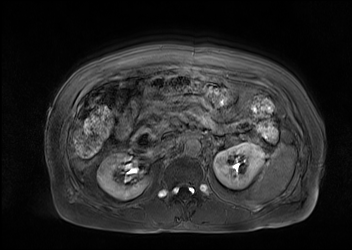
Hepatobiliary-phase MRI of the liver with Gd-EOB-DTPA, axial slice.
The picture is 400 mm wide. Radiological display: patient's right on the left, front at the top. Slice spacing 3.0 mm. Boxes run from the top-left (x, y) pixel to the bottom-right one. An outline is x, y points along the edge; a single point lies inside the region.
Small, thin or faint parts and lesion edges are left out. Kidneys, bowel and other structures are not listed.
The spleen is seen at (253, 150) to (292, 197). The right paraspinal muscle group lies at (157, 211). The left paraspinal muscle group lies at (214, 212).